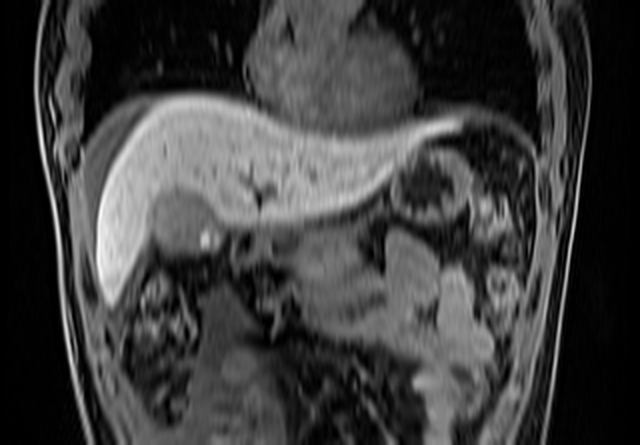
Hepatobiliary-phase MRI of the liver with Gd-EOB-DTPA, coronal reformatted image.
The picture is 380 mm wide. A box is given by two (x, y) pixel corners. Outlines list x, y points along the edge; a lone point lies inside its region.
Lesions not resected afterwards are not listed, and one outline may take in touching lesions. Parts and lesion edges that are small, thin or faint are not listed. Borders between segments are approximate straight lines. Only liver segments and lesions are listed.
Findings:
- Segment 2: outline (447, 111) (456, 111) (461, 117) (457, 130) (426, 136) (413, 147) (403, 165) (372, 191) (278, 191) (296, 160) (299, 131) (306, 131) (309, 137) (376, 137) (379, 131) (397, 131) (399, 126) (431, 121)
- Segment 3: outline (278, 192) (366, 192) (367, 195) (352, 206) (345, 206) (343, 211) (329, 211) (327, 216) (307, 216) (305, 221) (291, 221) (288, 227) (263, 227) (260, 218) (264, 203) (276, 197)
- Segment 4: outline (169, 96) (222, 96) (297, 132) (295, 160) (287, 180) (282, 186) (259, 186) (253, 193) (261, 216) (252, 227) (231, 227) (228, 221) (220, 221) (202, 196) (194, 191) (174, 191) (164, 150) (168, 127) (160, 109) (160, 101)
- Segment 5: outline (101, 202) (149, 203) (147, 236) (137, 249) (117, 297) (106, 297) (100, 281) (98, 213)
- Segment 8: outline (159, 101) (167, 127) (163, 150) (173, 191) (161, 191) (150, 202) (102, 201) (116, 158) (124, 150) (132, 132)
No resected lesion lies on this slice.